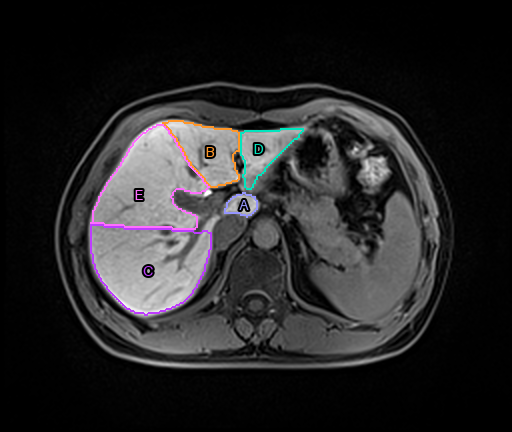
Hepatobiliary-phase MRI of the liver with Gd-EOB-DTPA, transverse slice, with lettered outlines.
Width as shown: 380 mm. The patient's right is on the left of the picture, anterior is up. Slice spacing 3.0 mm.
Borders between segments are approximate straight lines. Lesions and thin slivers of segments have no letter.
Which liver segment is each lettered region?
A: segment I
B: segment IV
C: segment VI
D: segment III
E: segment V